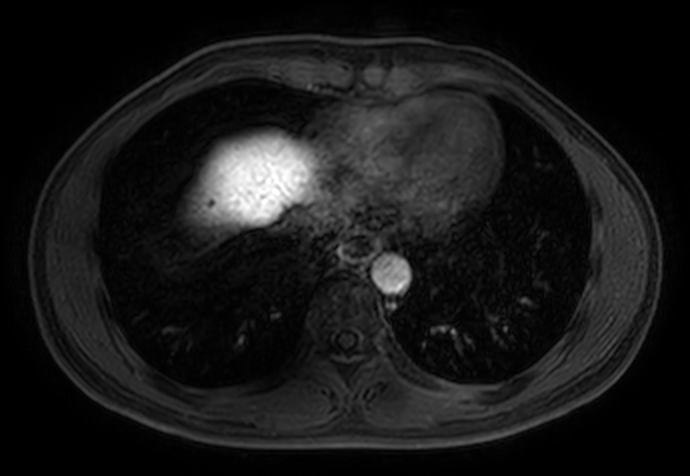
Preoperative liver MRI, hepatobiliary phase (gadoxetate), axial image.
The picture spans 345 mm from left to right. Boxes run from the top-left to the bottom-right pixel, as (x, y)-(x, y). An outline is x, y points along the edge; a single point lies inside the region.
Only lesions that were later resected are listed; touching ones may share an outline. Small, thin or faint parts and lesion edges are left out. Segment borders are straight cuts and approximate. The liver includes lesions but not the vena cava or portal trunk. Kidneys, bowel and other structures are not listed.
The liver occupies outline (264, 134) (287, 140) (307, 156) (307, 191) (284, 201) (281, 209) (263, 223) (198, 223) (192, 217) (192, 198) (216, 152) (232, 142).
No lesion that was later resected is cut by this slice.